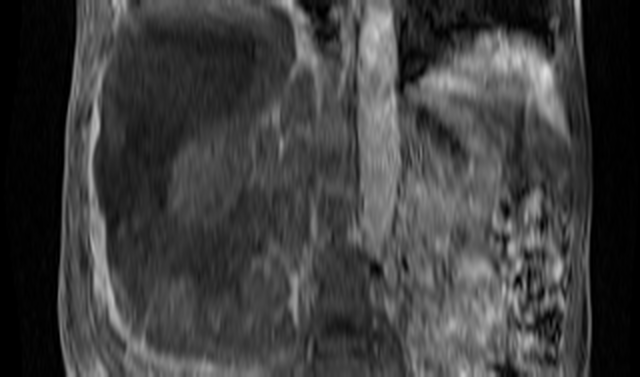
Preoperative liver MRI, hepatobiliary phase (gadoxetate), coronal reconstruction from the axial series.
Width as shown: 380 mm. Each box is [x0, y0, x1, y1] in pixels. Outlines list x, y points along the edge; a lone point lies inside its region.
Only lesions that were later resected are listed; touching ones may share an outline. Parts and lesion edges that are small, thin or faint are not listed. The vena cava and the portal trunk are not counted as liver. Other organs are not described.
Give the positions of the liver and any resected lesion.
The liver lies at box [84, 0, 333, 376] and outline 487,41 540,41 547,48 545,57 553,66 567,107 563,116 571,139 569,134 562,134 555,118 552,123 542,122 534,107 544,106 546,101 542,93 530,92 530,81 467,81 450,93 433,93 430,87 418,86 418,78 433,65 472,53. The hepatic lesion lies at [92, 0, 331, 376], measuring 241 mm on this slice, hypointense to the surrounding liver.